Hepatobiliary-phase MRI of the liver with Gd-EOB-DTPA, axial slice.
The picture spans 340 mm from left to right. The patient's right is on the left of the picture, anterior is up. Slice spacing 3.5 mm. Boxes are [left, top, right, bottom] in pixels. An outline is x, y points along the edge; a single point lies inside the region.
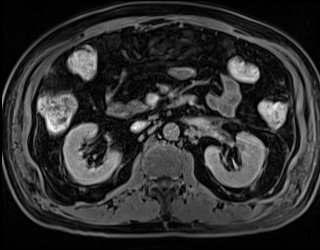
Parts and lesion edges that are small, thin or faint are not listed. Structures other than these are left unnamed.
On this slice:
- Right paraspinal musculature: outline 138,192 143,193 145,197 157,201 159,205 157,216 144,221 129,219 120,222 103,222 84,218 78,216 76,213 79,209 103,205 114,209 115,202 119,202 124,197
- Left paraspinal musculature: outline 188,188 212,199 215,202 216,208 221,209 225,204 236,204 249,206 254,212 249,216 223,221 200,220 197,218 182,221 173,215 171,203 174,199 185,194